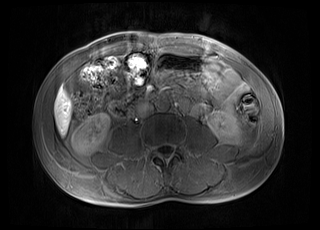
Gadoxetic acid (Gd-EOB-DTPA) enhanced liver MRI, hepatobiliary phase, transverse slice.
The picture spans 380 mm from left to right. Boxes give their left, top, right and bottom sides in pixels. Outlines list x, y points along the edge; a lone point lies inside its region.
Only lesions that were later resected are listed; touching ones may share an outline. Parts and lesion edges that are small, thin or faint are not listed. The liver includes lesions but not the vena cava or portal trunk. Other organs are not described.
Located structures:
- Liver: left=55, top=88, right=70, bottom=135
- Right paraspinal muscle group: left=102, top=159, right=161, bottom=197
- Left paraspinal muscle group: left=170, top=159, right=223, bottom=194